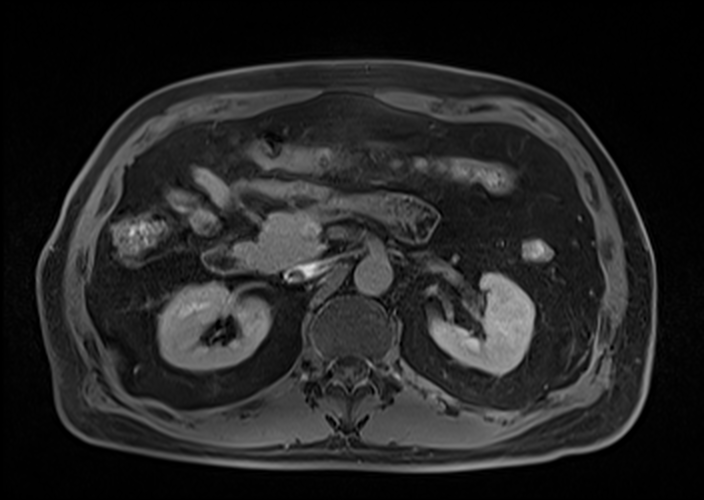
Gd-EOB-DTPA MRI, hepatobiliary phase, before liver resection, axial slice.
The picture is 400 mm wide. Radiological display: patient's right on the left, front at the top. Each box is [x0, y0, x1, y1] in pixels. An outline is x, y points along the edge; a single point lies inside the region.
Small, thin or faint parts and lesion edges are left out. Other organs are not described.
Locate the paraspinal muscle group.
Right paraspinal muscle group: [200, 390, 339, 445]. Left paraspinal muscle group: [354, 386, 499, 445].